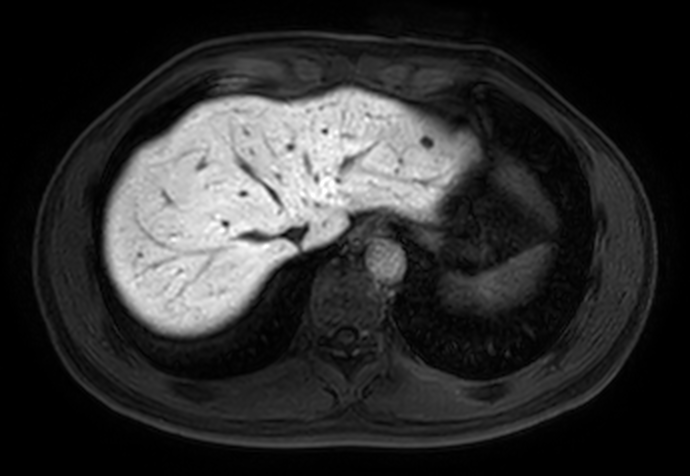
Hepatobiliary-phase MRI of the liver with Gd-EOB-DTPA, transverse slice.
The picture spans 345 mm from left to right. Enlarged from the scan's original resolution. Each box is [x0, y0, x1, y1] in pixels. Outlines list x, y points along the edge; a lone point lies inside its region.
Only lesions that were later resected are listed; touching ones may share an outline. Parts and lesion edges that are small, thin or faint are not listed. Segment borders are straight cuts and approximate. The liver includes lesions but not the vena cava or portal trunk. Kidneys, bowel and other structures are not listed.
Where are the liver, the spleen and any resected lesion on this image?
The liver lies at outline 348,88 435,116 475,138 475,159 447,186 431,213 410,215 389,205 356,209 347,214 347,227 339,235 313,247 304,245 303,223 286,227 277,235 293,251 263,276 237,313 209,329 164,331 138,315 112,275 106,247 110,200 136,152 206,102 255,96 291,104. The spleen occupies outline 542,244 549,246 549,257 537,277 521,293 504,299 495,307 476,307 464,303 448,283 450,276 467,280.
This slice passes through no resected lesion.